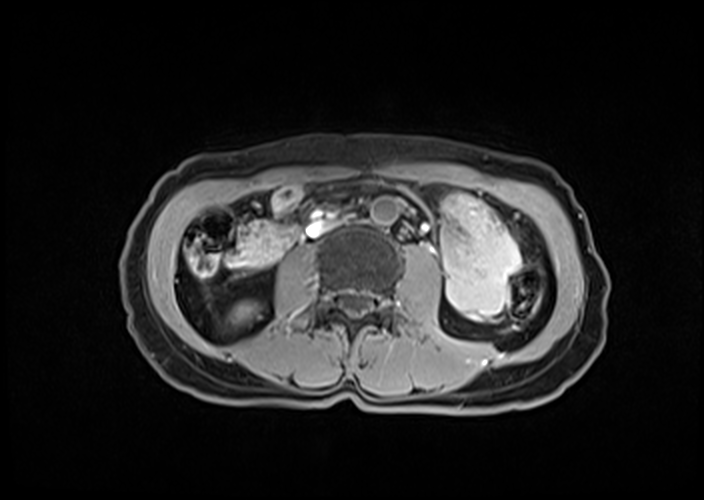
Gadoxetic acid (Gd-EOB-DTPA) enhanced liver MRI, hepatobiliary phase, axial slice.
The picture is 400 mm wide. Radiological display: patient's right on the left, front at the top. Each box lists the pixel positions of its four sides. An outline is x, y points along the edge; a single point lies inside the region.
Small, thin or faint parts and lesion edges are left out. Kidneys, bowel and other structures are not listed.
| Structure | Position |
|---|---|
| right paraspinal musculature | left=242, top=334, right=343, bottom=387 |
| left paraspinal musculature | left=358, top=338, right=479, bottom=393 |